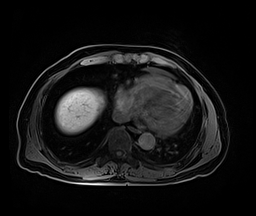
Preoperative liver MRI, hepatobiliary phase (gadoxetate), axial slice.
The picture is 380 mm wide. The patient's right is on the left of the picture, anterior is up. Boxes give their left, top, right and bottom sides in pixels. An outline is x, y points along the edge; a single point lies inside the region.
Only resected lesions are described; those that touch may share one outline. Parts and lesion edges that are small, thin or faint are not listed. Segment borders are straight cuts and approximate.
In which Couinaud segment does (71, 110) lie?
Segment VIII.
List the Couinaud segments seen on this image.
Segments IV, VII and VIII.
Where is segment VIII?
Outline (68, 93) (71, 93) (99, 111) (98, 114) (91, 123) (57, 123) (57, 106) (60, 100).
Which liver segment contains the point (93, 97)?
Segment IV.